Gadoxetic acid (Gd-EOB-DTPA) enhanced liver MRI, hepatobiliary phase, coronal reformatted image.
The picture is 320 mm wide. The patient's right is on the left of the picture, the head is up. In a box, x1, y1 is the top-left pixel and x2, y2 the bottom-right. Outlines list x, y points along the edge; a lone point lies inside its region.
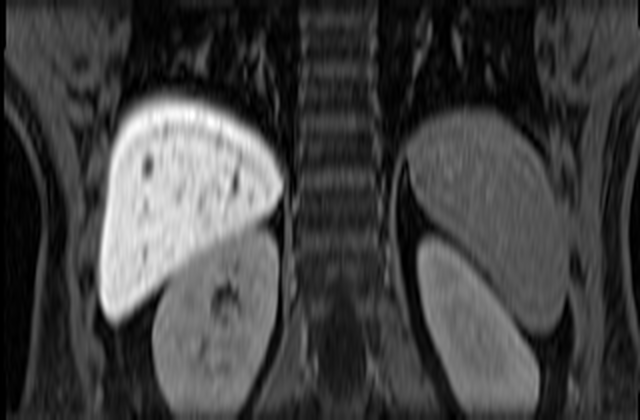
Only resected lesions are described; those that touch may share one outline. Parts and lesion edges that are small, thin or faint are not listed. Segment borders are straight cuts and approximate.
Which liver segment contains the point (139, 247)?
Segment VI.
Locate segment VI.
Outline 108,209 267,210 267,215 259,216 250,230 235,230 232,237 219,237 216,244 207,244 186,265 177,265 174,272 167,272 128,314 111,321 100,299 100,253.
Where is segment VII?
x1=108 y1=98 x2=281 y2=209.
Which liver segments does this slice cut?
Segments VI and VII.